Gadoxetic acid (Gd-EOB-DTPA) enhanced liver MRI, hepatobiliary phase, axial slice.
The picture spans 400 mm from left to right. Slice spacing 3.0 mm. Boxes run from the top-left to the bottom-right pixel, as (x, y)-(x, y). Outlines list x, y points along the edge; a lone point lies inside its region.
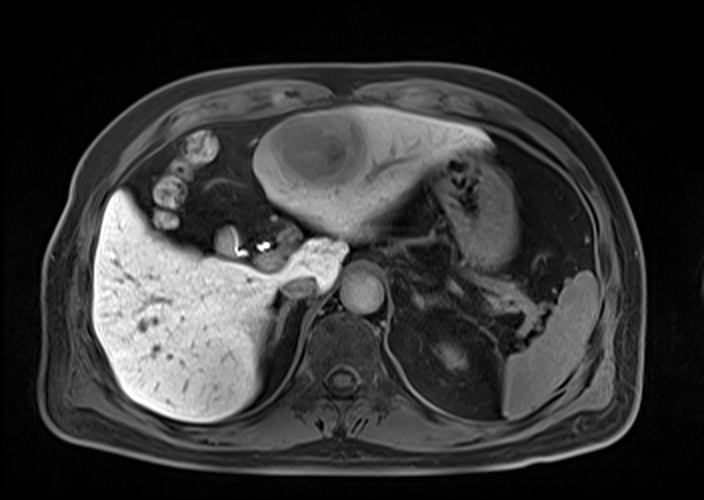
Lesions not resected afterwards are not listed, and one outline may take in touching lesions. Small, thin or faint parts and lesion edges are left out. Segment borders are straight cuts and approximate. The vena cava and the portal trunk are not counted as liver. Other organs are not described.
The liver occupies outline (338, 106) (451, 120) (485, 132) (493, 149) (442, 163) (374, 215) (367, 235) (344, 239) (325, 293) (315, 279) (275, 290) (257, 352) (261, 385) (239, 411) (194, 423) (136, 403) (92, 327) (108, 200) (129, 192) (147, 227) (178, 248) (277, 272) (306, 240) (338, 238) (270, 201) (256, 148) (286, 118). Spleen: outline (582, 274) (591, 276) (593, 315) (575, 363) (533, 407) (525, 413) (510, 415) (510, 410) (504, 407) (506, 372) (522, 352) (536, 345) (536, 340) (550, 325) (554, 310) (558, 309) (562, 290). The liver lesion is seen at outline (298, 116) (339, 116) (361, 126) (365, 132) (361, 142) (365, 152) (363, 165) (333, 185) (292, 181) (284, 173) (270, 142) (284, 122), in segment III, measuring 55 mm on this slice, hypointense to the surrounding liver.